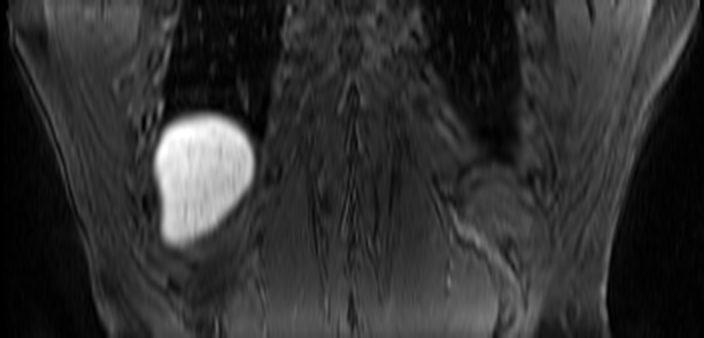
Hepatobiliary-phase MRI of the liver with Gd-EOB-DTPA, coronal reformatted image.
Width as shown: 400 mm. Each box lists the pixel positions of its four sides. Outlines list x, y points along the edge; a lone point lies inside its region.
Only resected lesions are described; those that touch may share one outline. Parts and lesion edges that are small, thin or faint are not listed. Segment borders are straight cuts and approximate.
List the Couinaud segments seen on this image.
Segments VI and VII.
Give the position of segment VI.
Outline (158, 169) (251, 169) (251, 178) (214, 231) (205, 231) (202, 237) (191, 237) (188, 242) (169, 242) (164, 236) (164, 202).
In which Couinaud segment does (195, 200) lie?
Segment VI.
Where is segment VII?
Outline (191, 116) (222, 116) (224, 121) (238, 127) (249, 143) (253, 167) (157, 168) (156, 159) (164, 133) (177, 121) (189, 121).